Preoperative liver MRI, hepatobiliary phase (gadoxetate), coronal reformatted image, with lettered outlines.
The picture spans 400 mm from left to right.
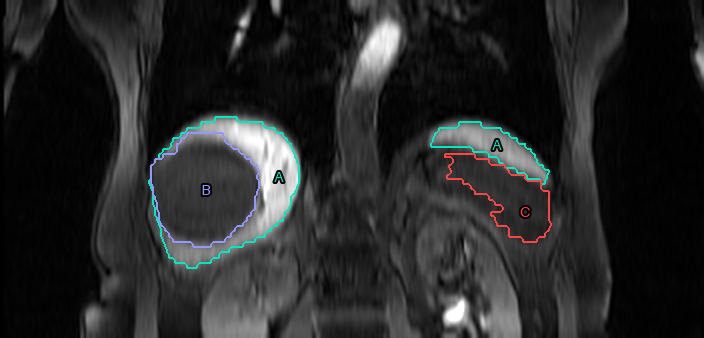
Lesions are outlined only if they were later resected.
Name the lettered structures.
A: liver
B: liver lesion (later resected)
C: spleen